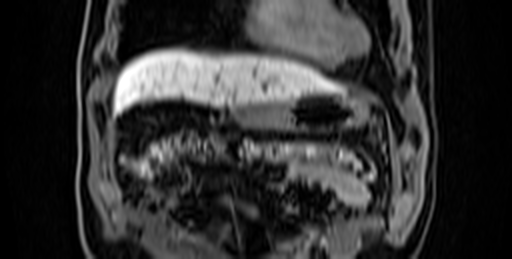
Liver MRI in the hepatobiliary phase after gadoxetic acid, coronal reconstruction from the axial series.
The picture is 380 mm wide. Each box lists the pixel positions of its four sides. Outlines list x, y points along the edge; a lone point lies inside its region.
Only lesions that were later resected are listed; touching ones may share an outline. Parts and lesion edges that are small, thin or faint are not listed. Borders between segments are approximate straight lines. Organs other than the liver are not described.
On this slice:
- Segment II: left=194, top=53, right=319, bottom=76
- Segment III: left=186, top=77, right=341, bottom=104
- Segment IV: left=114, top=49, right=197, bottom=108